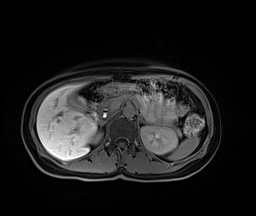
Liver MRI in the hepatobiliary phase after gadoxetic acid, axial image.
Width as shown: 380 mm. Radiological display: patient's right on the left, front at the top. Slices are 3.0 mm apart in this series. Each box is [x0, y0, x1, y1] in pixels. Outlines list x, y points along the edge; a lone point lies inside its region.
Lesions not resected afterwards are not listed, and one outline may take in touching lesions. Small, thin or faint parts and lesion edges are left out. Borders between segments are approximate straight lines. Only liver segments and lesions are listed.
Segment IV (left medial section) is seen at outline 67,86 77,86 77,87 75,89 74,89 72,91 71,91 69,93 68,93 63,88 64,87 66,87. Segment V (right anterior section, inferior): outline 61,88 67,93 67,104 73,110 77,111 84,116 91,119 93,123 37,124 38,112 43,101 49,94. Segment VI (right posterior section, inferior): outline 43,124 94,124 96,129 85,144 85,146 88,149 88,151 86,153 70,159 62,159 51,153 43,145 37,131 37,125.